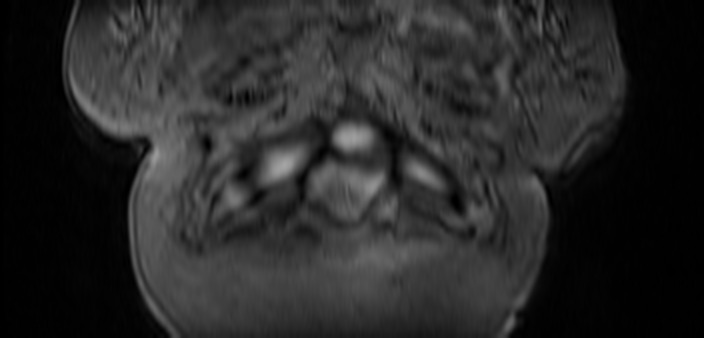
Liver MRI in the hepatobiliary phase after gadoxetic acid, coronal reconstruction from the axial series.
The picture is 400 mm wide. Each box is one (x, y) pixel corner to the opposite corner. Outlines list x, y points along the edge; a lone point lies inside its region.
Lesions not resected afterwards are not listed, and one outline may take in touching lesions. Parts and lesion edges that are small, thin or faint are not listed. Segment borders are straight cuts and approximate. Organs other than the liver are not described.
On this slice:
- Segment II: (344, 116) to (381, 142)
- Segment III: (421, 165)
- Segment IV: point (281, 157) and outline 345,116 348,116 349,120 347,122 347,125 343,133 343,141 342,142 335,142 334,138 330,135 330,128 332,125 332,122 333,121 343,121
No resected lesion lies on this slice.